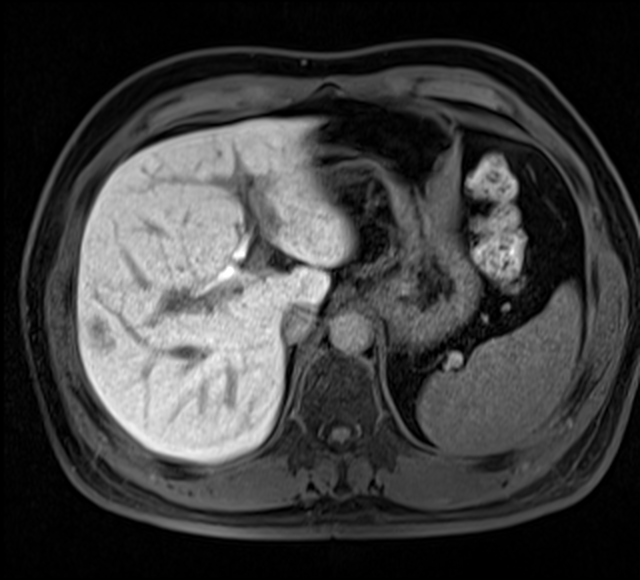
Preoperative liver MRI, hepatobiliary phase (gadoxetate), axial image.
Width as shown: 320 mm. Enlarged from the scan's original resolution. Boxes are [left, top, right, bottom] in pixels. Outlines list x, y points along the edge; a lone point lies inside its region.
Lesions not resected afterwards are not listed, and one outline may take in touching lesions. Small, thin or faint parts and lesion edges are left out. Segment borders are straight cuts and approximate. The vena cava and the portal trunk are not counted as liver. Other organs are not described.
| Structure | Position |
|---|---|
| liver | [78, 118, 349, 461] |
| spleen | outline 564,286 571,288 577,300 579,331 565,387 553,407 517,443 483,451 442,447 418,417 418,396 422,390 434,378 465,370 474,354 486,344 529,328 554,303 554,296 |
| focal liver lesion | [84, 316, 117, 359]; lying in segment 8; longest diameter 22 mm here |